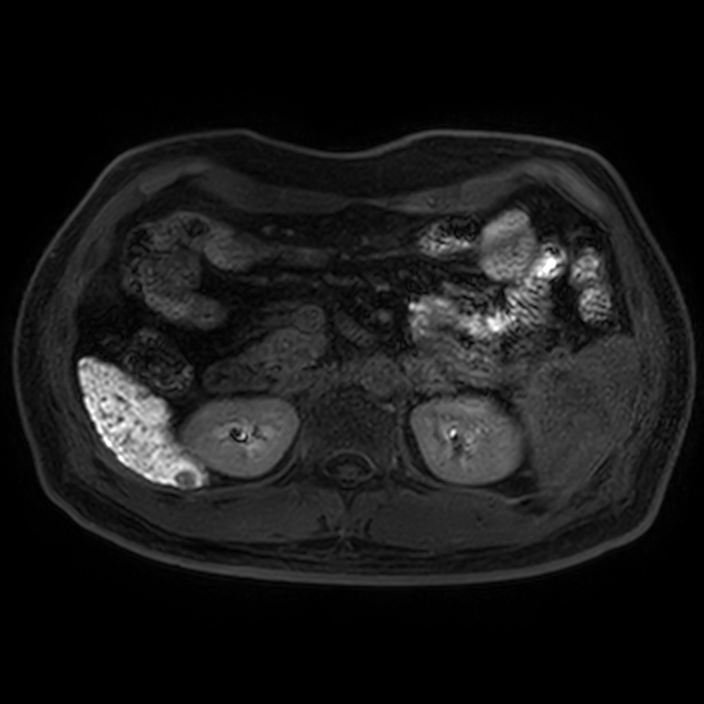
Hepatobiliary-phase MRI of the liver with Gd-EOB-DTPA, transverse slice.
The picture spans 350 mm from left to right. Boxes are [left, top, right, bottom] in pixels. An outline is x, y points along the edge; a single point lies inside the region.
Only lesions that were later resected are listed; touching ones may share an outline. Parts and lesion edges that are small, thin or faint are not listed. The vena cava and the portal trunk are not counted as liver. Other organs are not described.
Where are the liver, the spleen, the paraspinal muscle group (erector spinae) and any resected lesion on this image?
The liver lies at outline 80,356 89,356 123,372 167,402 171,410 167,422 171,439 196,466 205,470 207,487 170,489 148,481 100,441 86,394 76,377. The spleen occupies [526, 336, 631, 485]. The right paraspinal muscle group (erector spinae) occupies [170, 486, 343, 537]. The left paraspinal muscle group (erector spinae) lies at [352, 490, 539, 545].